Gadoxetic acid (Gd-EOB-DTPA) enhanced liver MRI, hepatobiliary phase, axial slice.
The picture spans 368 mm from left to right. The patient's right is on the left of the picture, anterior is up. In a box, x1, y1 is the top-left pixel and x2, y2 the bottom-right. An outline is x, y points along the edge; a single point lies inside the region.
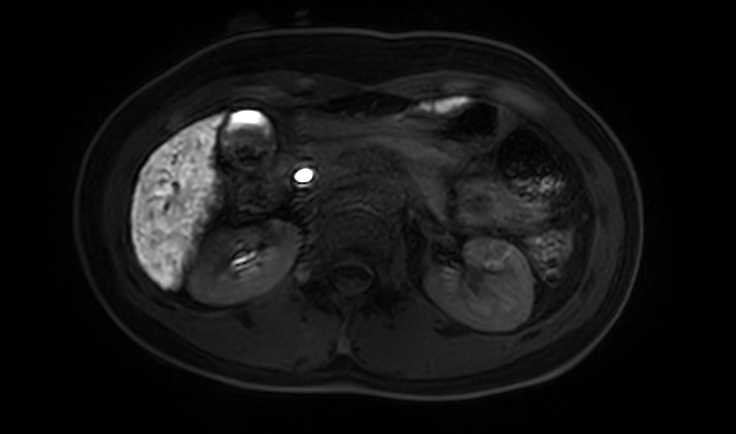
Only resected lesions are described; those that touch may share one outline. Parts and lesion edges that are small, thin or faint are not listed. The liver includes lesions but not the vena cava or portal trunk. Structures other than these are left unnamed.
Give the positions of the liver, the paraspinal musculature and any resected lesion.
The liver is seen at x1=130 y1=114 x2=223 y2=291. The right paraspinal musculature is seen at x1=194 y1=286 x2=339 y2=365. Left paraspinal musculature: x1=352 y1=304 x2=505 y2=373.
No resected lesion lies on this slice.